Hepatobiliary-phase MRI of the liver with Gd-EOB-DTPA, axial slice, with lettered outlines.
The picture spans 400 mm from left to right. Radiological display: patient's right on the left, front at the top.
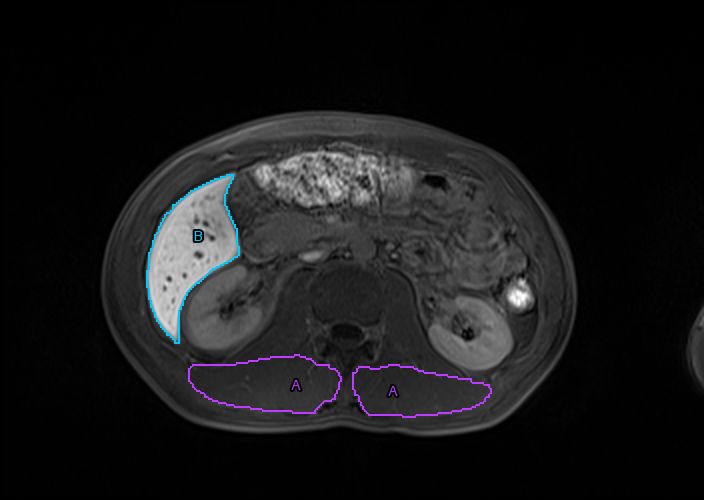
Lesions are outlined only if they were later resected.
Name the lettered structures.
A: back muscle group (paraspinal)
B: liver